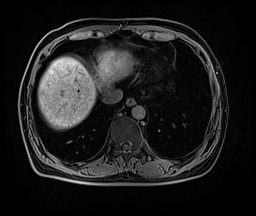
Gadoxetic acid (Gd-EOB-DTPA) enhanced liver MRI, hepatobiliary phase, transverse slice.
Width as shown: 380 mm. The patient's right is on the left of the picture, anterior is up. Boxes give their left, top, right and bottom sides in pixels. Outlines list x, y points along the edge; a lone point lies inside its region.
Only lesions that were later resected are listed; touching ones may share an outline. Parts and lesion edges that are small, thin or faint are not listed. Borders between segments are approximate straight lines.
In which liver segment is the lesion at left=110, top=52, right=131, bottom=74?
S2.
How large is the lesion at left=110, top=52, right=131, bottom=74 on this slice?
About 38 mm.
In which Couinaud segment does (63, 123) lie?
S7.
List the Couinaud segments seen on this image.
S2, S4, S7 and S8.
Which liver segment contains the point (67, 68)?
S4.
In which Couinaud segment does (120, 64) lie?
S2.